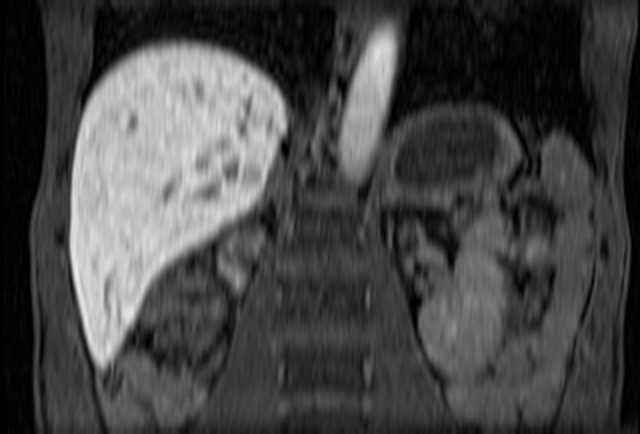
Liver MRI in the hepatobiliary phase after gadoxetic acid, coronal reformatted image.
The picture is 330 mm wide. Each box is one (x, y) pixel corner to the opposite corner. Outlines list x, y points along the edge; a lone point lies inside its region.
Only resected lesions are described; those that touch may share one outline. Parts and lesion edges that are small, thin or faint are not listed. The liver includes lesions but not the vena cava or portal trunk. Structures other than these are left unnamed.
The liver occupies outline 153,41 214,41 217,47 230,47 233,54 276,81 287,127 279,137 279,154 271,157 273,167 261,201 251,202 242,216 219,223 200,250 171,257 113,364 93,365 72,283 68,242 72,157 84,110 100,76 125,54 150,47. Spleen: outline 553,129 563,130 567,140 579,150 587,171 587,195 575,196 572,202 563,202 558,191 547,189 544,181 544,144.
No resected lesion lies on this slice.